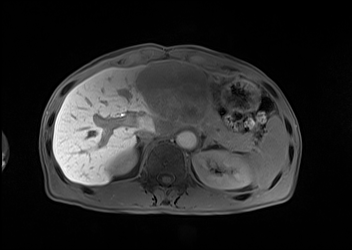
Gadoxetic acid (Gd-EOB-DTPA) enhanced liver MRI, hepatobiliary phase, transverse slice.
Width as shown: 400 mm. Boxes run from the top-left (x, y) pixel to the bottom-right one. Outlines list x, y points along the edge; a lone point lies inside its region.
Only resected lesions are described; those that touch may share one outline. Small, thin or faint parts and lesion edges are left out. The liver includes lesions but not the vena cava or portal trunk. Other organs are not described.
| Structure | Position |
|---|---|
| liver | outline 167,59 195,64 211,76 209,80 211,105 208,115 197,125 183,125 165,135 138,128 136,143 109,165 109,180 104,184 82,184 70,180 61,170 52,149 56,117 66,95 82,81 105,69 112,67 131,68 148,64 151,61 |
| spleen | outline 273,116 278,117 282,125 281,159 276,170 272,174 270,183 264,188 261,188 257,181 257,175 253,164 253,154 256,153 260,148 267,132 267,123 |
| focal liver lesion | outline 164,61 186,62 204,71 211,88 211,102 208,115 197,125 183,125 171,133 161,135 153,127 154,115 149,111 141,93 135,87 135,81 138,73 148,65; longest diameter 92 mm here; darker than the surrounding parenchyma |